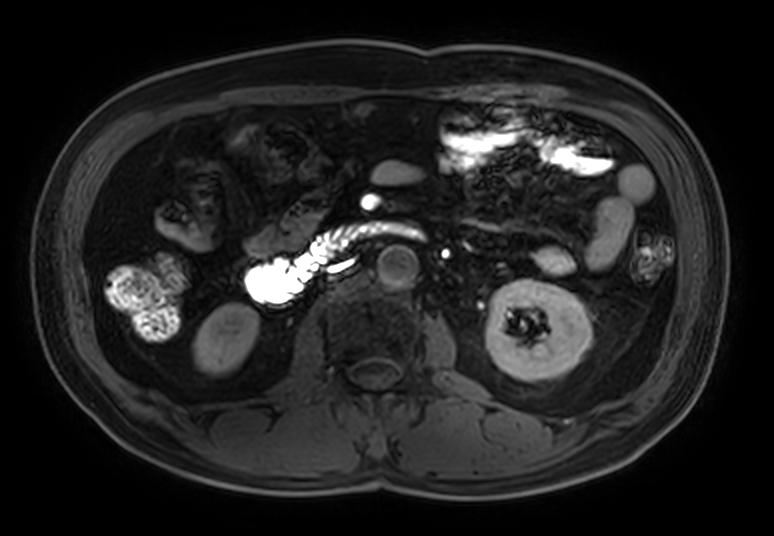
Hepatobiliary-phase MRI of the liver with Gd-EOB-DTPA, transverse slice.
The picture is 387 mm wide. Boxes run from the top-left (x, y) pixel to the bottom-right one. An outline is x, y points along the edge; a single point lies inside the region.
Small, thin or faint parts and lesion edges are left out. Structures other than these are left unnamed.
{"right paraspinal muscle group (erector spinae)": "(210, 382) to (371, 471)", "left paraspinal muscle group (erector spinae)": "(386, 400) to (553, 475)"}